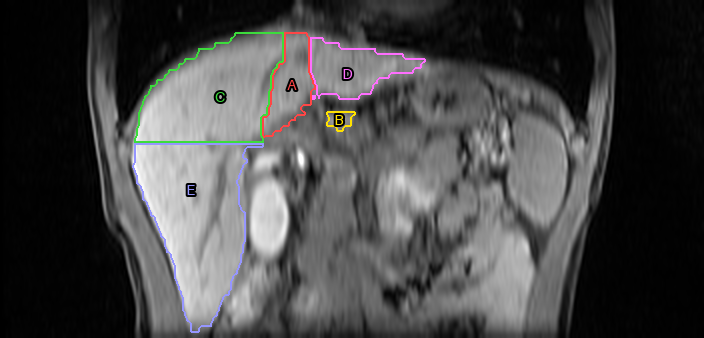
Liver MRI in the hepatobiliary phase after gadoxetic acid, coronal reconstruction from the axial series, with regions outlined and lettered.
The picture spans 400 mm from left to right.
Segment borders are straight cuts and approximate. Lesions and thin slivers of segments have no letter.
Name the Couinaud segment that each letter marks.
A: segment IV
B: segment I
C: segment VIII
D: segment II
E: segment V